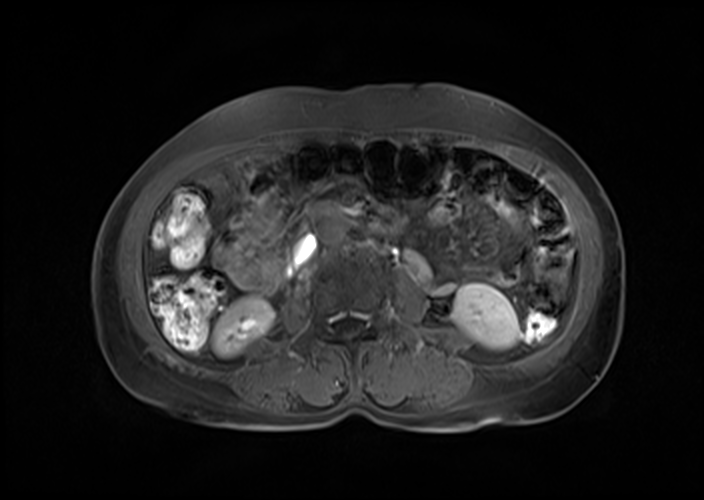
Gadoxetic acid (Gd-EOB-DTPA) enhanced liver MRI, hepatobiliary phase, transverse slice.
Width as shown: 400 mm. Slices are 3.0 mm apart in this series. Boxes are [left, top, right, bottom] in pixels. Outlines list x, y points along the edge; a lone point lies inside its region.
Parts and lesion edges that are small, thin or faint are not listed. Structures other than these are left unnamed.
{"right back muscle group (paraspinal)": "[236, 352, 343, 405]", "left back muscle group (paraspinal)": "[368, 342, 473, 405]"}